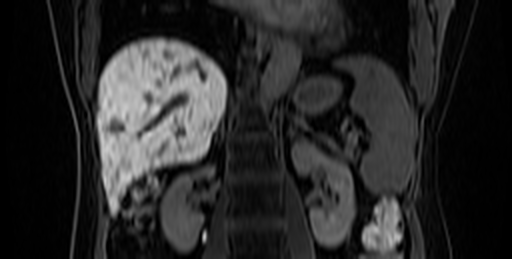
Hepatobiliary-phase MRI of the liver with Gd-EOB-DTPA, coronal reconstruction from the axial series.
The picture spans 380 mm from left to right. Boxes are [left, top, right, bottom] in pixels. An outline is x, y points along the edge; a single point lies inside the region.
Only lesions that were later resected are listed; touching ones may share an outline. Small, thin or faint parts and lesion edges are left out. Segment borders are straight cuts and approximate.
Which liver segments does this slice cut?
Segments V, VI, VII and VIII.
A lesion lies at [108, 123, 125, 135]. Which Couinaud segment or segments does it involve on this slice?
Segment V.
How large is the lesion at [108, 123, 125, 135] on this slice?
About 14 mm.
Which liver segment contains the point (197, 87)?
Segment VII.
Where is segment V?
Outline 98,119 159,119 160,123 169,128 169,138 175,140 181,152 187,153 187,159 177,159 175,163 159,163 156,168 140,172 125,186 117,202 117,208 111,209 102,171.
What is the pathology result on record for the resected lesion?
Acute liver injury.